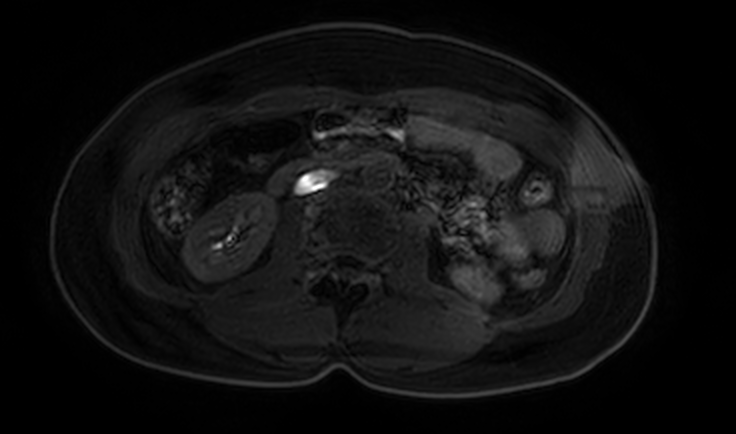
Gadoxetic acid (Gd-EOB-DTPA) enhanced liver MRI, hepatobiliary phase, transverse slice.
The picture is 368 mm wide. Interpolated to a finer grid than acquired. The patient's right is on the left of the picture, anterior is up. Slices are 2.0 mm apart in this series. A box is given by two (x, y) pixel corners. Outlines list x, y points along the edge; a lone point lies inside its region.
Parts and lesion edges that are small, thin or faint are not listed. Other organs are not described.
{"right paraspinal muscle group": "outline (274, 280) (291, 280) (308, 302) (335, 310) (339, 324) (335, 337) (317, 361) (260, 359) (228, 345) (210, 331) (206, 321) (210, 304) (261, 290)", "left paraspinal muscle group": "outline (384, 300) (437, 306) (477, 320) (485, 328) (485, 343) (459, 363) (427, 371) (372, 365) (352, 349) (346, 330) (356, 314) (375, 308)"}